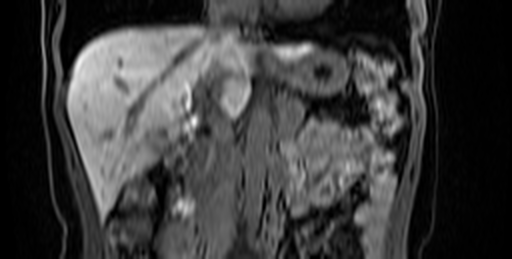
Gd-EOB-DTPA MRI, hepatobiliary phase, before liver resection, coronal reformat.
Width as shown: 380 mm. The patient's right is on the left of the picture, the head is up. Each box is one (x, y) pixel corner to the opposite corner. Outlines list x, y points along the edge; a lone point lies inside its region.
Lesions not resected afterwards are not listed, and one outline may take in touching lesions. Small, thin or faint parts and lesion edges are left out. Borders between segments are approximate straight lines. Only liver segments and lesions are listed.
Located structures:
- Couinaud segment I: outline 215,64 221,69 242,73 245,77 247,99 237,116 228,116 224,112 220,104 220,94 212,78 208,76 212,65
- Couinaud segment II: outline 227,32 233,33 239,45 247,45 251,49 247,57 247,68 221,68 216,63 218,41 and outline 278,45 311,45 311,51 300,56 298,60 281,60 274,51
- Couinaud segment IV: outline 193,28 202,28 204,32 214,36 217,41 217,51 215,53 215,63 211,65 207,76 203,76 196,84 191,86 189,95 183,102 183,108 180,112 178,108 178,82 194,43
- Couinaud segment V: outline 68,109 179,110 173,124 167,124 165,128 159,128 156,133 151,134 149,144 153,150 153,160 121,183 111,209 103,217 78,148
- Couinaud segment VIII: outline 115,28 191,29 193,43 177,82 177,108 68,108 74,65 82,49 91,40 97,40 103,32 113,32
This slice passes through no resected lesion.